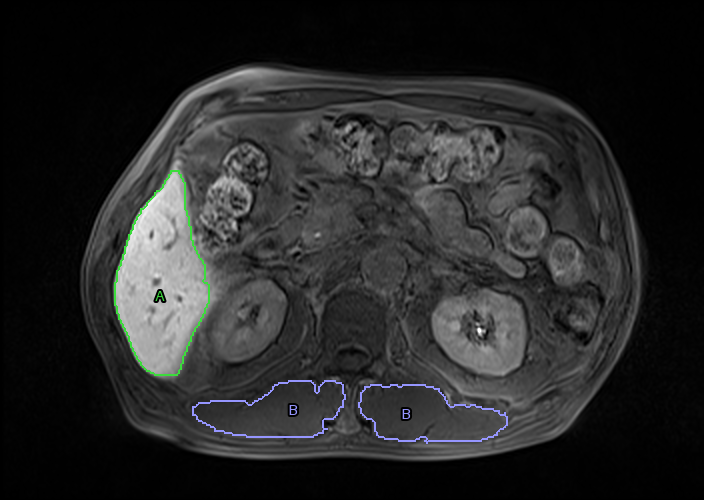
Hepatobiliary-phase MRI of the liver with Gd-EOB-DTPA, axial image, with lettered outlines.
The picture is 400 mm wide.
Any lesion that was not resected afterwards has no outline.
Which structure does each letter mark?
A: liver
B: back muscle group (paraspinal)